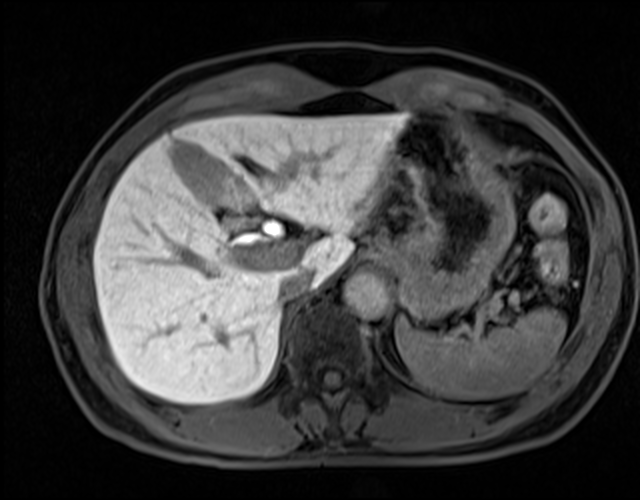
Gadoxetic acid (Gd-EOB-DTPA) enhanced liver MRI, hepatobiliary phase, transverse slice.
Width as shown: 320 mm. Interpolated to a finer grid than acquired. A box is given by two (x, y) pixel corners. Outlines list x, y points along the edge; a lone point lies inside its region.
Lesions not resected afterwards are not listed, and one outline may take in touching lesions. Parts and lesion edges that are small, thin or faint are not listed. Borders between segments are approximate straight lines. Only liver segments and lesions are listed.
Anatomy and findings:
- Segment I: (326, 256)
- Segment III: (322, 169)
- Segment IV: (237, 140)
- Segment V: (154, 227)
- Segment VI: (195, 344)
This slice passes through no resected lesion.